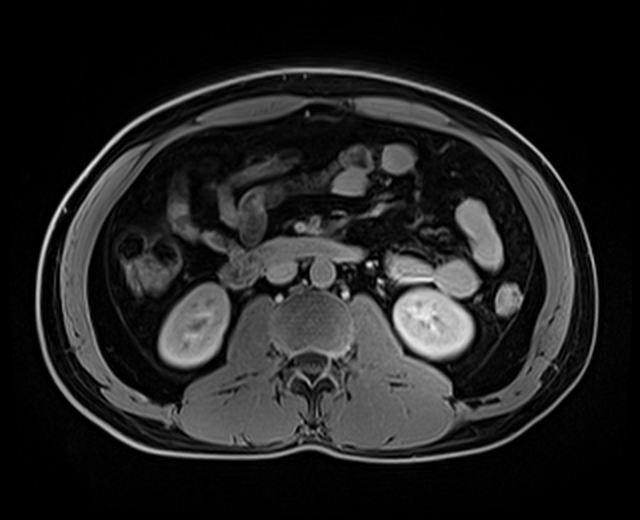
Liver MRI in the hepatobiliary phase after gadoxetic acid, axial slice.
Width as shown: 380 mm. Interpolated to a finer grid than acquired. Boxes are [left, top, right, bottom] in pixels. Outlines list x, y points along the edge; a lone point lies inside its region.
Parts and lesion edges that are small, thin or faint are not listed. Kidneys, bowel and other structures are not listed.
The right paraspinal musculature occupies [182, 382, 307, 443]. The left paraspinal musculature is seen at [320, 380, 451, 445].